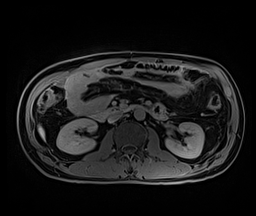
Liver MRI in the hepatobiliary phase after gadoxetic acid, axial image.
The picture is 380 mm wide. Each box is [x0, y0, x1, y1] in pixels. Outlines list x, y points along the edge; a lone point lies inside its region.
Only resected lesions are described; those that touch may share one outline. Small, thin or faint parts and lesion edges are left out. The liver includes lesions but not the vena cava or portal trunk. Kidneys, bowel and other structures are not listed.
The right paraspinal muscle group is seen at outline 111,158 113,158 116,162 123,161 124,159 128,162 128,168 125,172 125,177 122,177 120,175 119,175 117,178 98,177 79,174 70,171 70,167 76,163 86,161 102,163. The left paraspinal muscle group is seen at outline 149,158 154,162 182,162 189,165 190,170 180,176 137,177 138,171 134,170 133,161 138,160 144,163 145,159.
No resected lesion lies on this slice.